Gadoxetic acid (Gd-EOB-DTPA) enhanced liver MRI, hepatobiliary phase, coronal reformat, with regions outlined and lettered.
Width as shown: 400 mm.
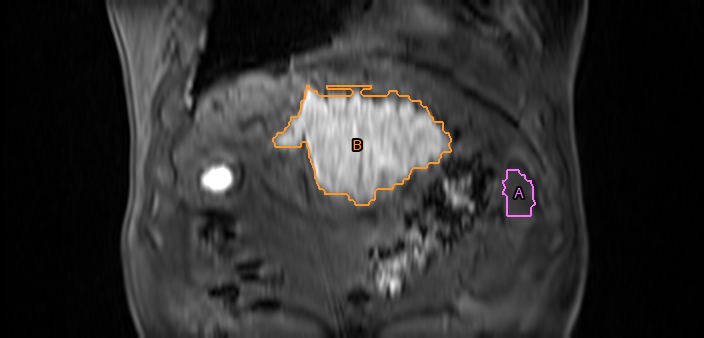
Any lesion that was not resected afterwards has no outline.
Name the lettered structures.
A: spleen
B: liver